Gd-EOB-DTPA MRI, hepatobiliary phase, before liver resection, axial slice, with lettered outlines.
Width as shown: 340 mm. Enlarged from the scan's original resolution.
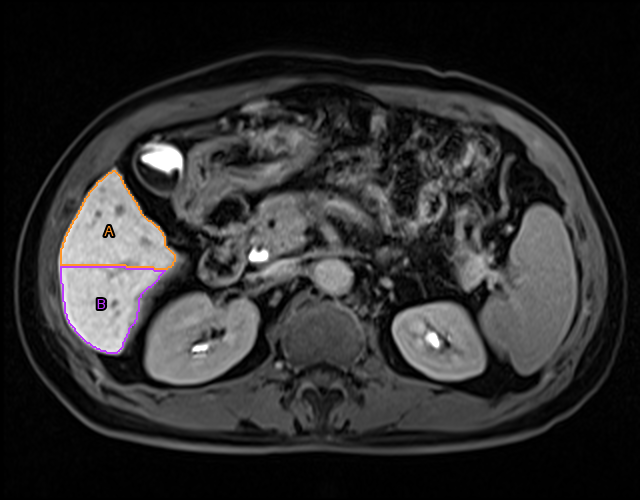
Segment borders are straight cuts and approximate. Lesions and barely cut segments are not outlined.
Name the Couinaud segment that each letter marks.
A: segment 5
B: segment 6